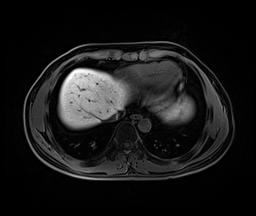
Gadoxetic acid (Gd-EOB-DTPA) enhanced liver MRI, hepatobiliary phase, transverse slice.
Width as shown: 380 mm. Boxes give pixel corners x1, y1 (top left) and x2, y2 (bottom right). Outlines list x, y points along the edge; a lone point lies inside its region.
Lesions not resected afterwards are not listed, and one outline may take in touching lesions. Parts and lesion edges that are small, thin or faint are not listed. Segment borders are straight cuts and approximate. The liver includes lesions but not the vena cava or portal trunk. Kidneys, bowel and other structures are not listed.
The liver is seen at outline 81,68 88,68 93,69 98,72 108,73 113,77 119,79 129,88 130,100 125,105 124,108 118,109 116,112 108,117 103,118 101,121 97,123 82,128 74,128 66,124 64,121 61,119 57,110 57,101 60,88 63,85 64,80 75,70 and outline 185,93 190,97 194,103 194,114 188,120 170,119 164,121 163,118 157,113 170,107.